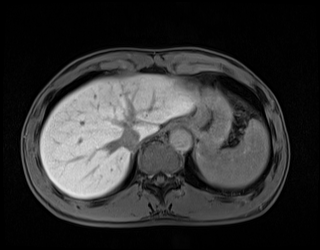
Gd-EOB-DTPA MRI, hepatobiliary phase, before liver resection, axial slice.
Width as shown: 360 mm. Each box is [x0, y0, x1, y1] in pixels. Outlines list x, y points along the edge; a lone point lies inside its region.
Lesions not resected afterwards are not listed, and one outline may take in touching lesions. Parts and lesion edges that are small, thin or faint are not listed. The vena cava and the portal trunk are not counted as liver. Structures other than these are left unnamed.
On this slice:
- Liver: outline 133,74 177,77 195,98 195,103 188,114 170,117 142,140 131,126 124,128 116,141 128,149 129,166 123,181 110,192 95,198 77,198 61,192 45,175 39,154 40,133 49,113 63,97 79,87 100,79 123,78
- Spleen: outline 253,120 261,124 267,135 267,157 260,172 249,182 239,186 221,185 209,180 201,171 195,157 197,144 202,144 210,151 233,150 244,141 249,125
No lesion that was later resected is cut by this slice.